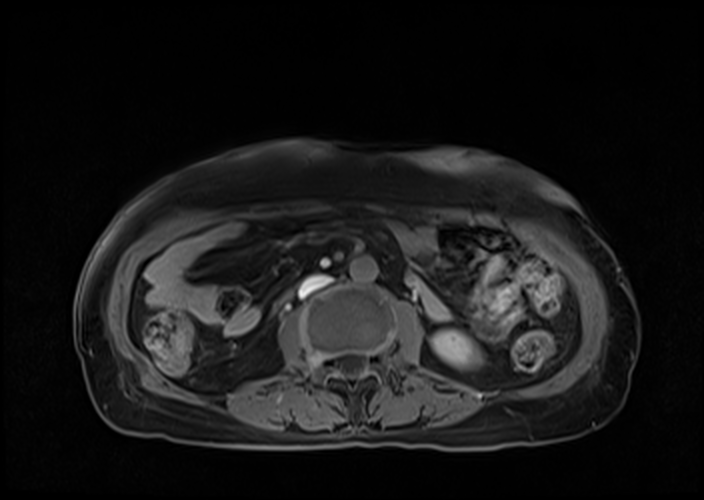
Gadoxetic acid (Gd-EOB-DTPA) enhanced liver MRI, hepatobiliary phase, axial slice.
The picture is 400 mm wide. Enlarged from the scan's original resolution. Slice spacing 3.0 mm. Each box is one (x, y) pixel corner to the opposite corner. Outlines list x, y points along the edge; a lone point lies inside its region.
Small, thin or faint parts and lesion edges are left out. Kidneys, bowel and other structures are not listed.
Anatomy and findings:
- Right paraspinal musculature: outline 288,388 301,388 308,396 318,392 339,396 343,400 343,409 339,412 343,421 327,429 304,429 295,419 282,421 279,427 264,427 238,417 230,409 234,400 265,398
- Left paraspinal musculature: outline 410,376 419,376 438,394 469,396 475,400 475,407 451,421 432,421 418,415 411,421 384,425 381,419 372,419 370,410 374,398 384,390 401,396